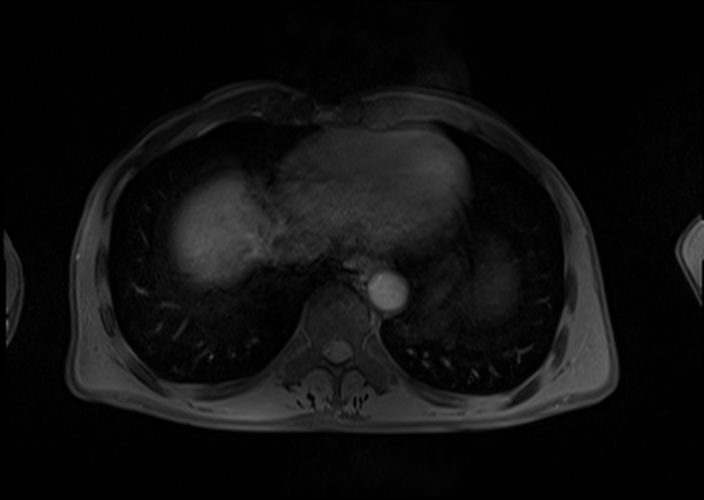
Liver MRI in the hepatobiliary phase after gadoxetic acid, transverse slice.
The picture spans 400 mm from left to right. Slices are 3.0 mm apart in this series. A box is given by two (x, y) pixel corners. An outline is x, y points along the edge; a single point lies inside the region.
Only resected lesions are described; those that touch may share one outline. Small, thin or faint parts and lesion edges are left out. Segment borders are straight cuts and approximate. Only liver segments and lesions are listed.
{"segment VII (right posterior section, superior)": "outline (184, 262) (199, 262) (200, 264) (221, 264) (222, 266) (231, 266) (231, 267) (229, 269) (226, 269) (225, 271) (222, 271) (221, 273) (198, 273) (197, 271) (194, 271) (193, 269) (190, 269)", "segment VIII (right anterior section, superior)": "outline (224, 178) (237, 180) (255, 198) (261, 210) (265, 239) (259, 245) (244, 245) (233, 265) (182, 261) (178, 253) (178, 228) (188, 208) (210, 184)"}
This slice passes through no resected lesion.